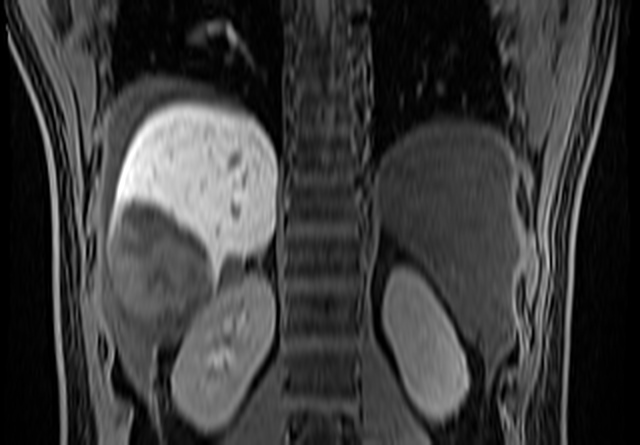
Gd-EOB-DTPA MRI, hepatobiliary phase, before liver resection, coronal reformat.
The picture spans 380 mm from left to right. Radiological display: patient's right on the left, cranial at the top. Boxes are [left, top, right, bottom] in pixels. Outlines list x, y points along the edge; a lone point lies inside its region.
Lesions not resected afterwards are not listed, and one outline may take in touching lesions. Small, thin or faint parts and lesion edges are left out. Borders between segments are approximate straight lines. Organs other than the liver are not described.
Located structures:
- S6: outline 116,202 274,202 275,221 264,247 254,252 233,252 223,259 215,297 204,313 194,313 182,323 125,323 126,309 120,307 120,299 108,286 106,244
- S7: outline 183,101 190,101 193,106 218,106 221,111 244,111 257,122 275,158 277,180 273,201 116,201 124,163 144,122 155,111 162,111 165,106 180,106
- Lesion: outline 135,192 152,192 155,202 174,212 179,223 197,228 207,244 215,297 204,313 190,313 182,323 124,322 126,309 108,286 106,244 118,198; lying in S6; measuring 85 mm on this slice; hypointense relative to the liver